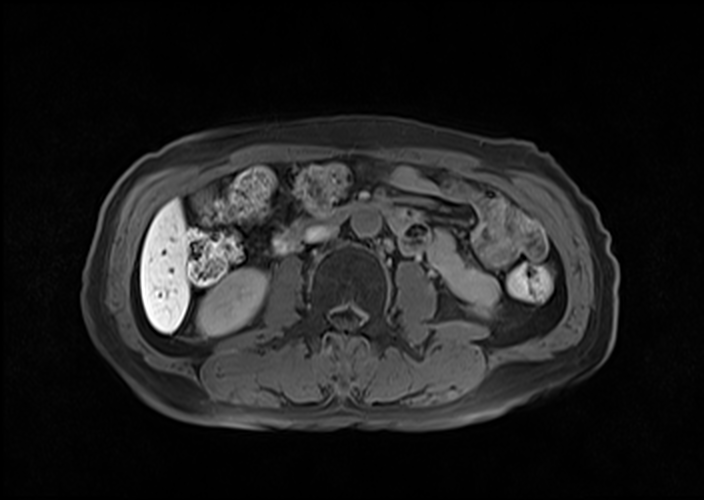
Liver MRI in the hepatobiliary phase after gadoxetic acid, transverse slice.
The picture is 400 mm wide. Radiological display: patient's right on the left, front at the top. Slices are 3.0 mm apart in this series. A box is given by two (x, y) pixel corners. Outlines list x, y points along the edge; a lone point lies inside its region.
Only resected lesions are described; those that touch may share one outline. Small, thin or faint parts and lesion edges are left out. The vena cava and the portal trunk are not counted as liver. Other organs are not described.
Liver: outline (174, 198) (181, 198) (185, 220) (185, 281) (189, 301) (179, 325) (171, 333) (162, 333) (152, 325) (142, 305) (140, 266) (148, 228) (162, 206). The right paraspinal muscle group lies at outline (296, 346) (305, 346) (306, 356) (319, 356) (329, 364) (327, 383) (319, 388) (317, 401) (290, 401) (283, 393) (266, 385) (263, 389) (281, 402) (279, 407) (232, 403) (198, 381) (198, 366) (210, 356) (215, 360) (222, 354). The left paraspinal muscle group lies at outline (452, 346) (473, 346) (479, 352) (477, 381) (453, 399) (408, 407) (408, 400) (425, 398) (426, 394) (416, 391) (368, 401) (366, 394) (354, 387) (352, 364) (362, 354) (381, 358) (386, 350) (395, 350) (421, 364) (426, 356).